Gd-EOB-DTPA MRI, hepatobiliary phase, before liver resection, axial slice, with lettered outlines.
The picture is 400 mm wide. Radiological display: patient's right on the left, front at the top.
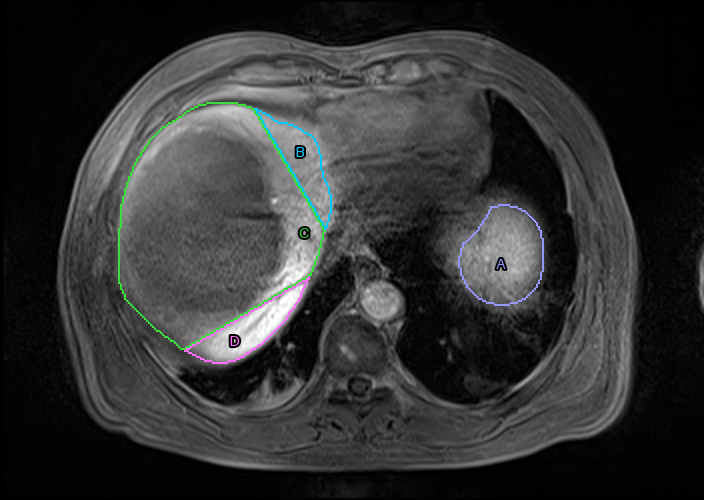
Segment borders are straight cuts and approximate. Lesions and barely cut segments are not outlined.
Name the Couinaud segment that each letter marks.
A: segment II
B: segment IV
C: segment VIII
D: segment VII